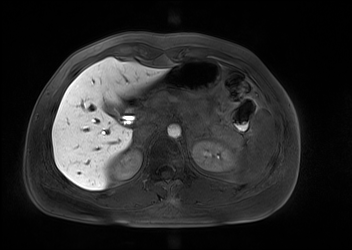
Gadoxetic acid (Gd-EOB-DTPA) enhanced liver MRI, hepatobiliary phase, axial image.
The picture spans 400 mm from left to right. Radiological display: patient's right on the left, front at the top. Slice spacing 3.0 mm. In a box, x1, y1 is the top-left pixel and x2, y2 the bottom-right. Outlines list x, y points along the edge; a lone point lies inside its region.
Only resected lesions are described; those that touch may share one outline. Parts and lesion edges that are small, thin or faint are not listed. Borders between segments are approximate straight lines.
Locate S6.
Outline 127,140 129,140 127,145 107,162 105,166 106,182 101,189 88,189 78,185 59,169 55,161 55,158 58,157.
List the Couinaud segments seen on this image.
S3, S4, S5 and S6.
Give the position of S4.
Outline 108,57 112,57 120,61 132,61 131,92 122,95 111,103 106,101 77,78 87,68.
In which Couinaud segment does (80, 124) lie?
S5.
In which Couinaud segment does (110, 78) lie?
S4.